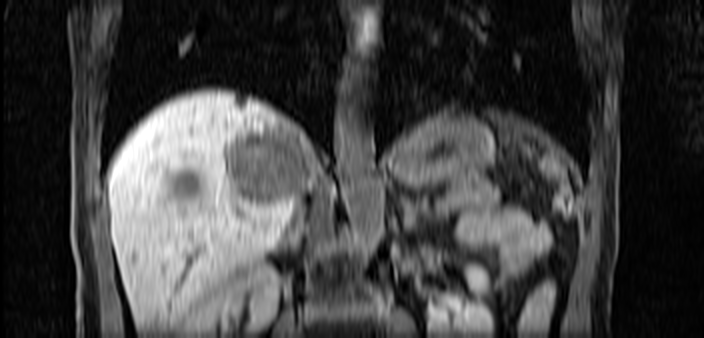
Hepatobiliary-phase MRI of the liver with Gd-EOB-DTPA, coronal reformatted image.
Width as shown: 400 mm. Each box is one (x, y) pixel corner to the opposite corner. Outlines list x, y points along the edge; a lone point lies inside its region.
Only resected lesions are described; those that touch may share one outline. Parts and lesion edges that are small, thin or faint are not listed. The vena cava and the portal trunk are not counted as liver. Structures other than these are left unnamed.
The liver is seen at (110, 90) to (315, 337). Spleen: (542, 158) to (569, 184). The liver lesion is seen at (170, 169) to (209, 210) and (224, 127) to (313, 205), 53 mm across on this slice (largest piece), hypointense relative to the liver.